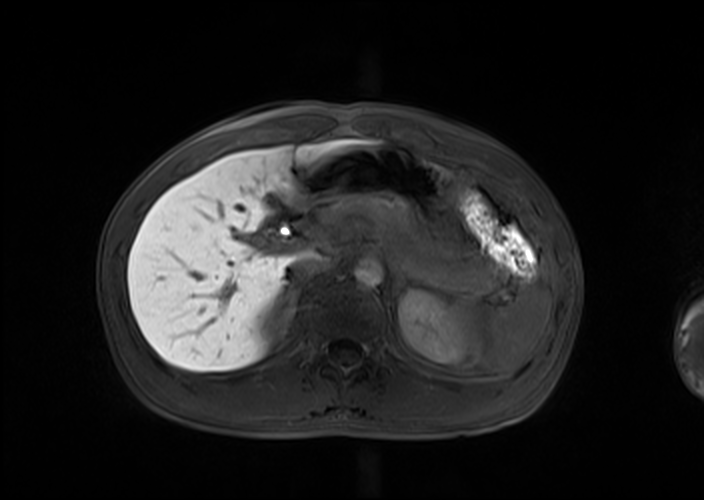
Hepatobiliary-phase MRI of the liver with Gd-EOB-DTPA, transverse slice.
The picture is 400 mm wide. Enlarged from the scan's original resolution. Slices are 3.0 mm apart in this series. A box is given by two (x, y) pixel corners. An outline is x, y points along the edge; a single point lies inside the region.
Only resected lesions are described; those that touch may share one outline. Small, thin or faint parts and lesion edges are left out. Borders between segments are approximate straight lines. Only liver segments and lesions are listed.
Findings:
- S3: (307, 154)
- S4: (246, 177)
- S7: (201, 323)
- S8: (193, 229)
No lesion that was later resected is cut by this slice.